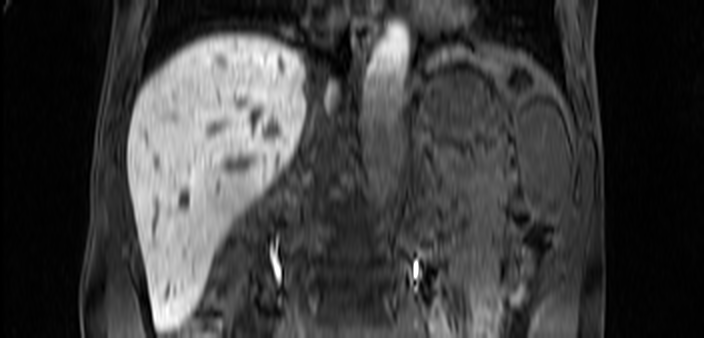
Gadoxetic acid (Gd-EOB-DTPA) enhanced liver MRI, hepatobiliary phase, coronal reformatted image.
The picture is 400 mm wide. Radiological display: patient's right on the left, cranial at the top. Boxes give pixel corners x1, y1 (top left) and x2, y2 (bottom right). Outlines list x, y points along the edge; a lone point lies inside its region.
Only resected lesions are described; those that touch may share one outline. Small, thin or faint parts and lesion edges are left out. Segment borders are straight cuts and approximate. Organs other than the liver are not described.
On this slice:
- Segment V: (146, 145)
- Segment VI: (182, 213) and (164, 322)
- Segment VII: (248, 84)